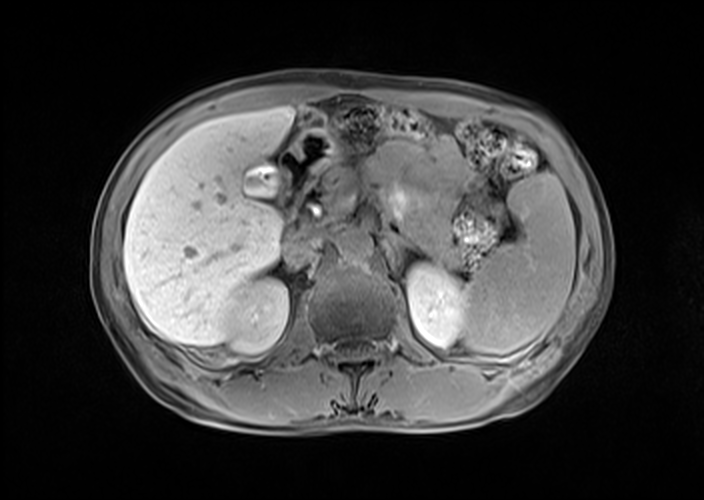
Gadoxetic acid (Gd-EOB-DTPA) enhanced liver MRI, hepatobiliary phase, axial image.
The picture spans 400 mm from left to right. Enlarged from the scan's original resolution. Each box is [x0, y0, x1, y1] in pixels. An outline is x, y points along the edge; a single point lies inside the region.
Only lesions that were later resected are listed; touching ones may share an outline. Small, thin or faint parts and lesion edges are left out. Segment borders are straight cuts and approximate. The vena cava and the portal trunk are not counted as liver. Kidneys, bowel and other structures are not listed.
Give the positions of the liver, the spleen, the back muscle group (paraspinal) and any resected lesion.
The liver occupies outline 280,106 293,112 285,139 271,153 252,157 235,180 235,193 244,202 261,204 279,214 283,227 277,259 258,269 249,283 227,298 219,343 188,345 172,339 146,317 126,279 124,232 136,192 152,164 194,128 228,114 277,110. Spleen: outline 534,174 553,176 569,214 569,293 563,298 561,311 537,335 509,351 480,351 468,339 472,290 498,256 513,254 524,245 524,214 512,209 510,192. The right back muscle group (paraspinal) lies at outline 310,362 320,372 341,368 349,374 347,399 336,401 327,413 264,417 232,407 218,395 220,384 244,378 259,380 264,374 303,368. Left back muscle group (paraspinal): (413, 390).
This slice passes through no resected lesion.